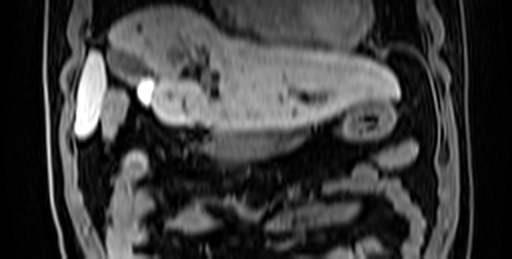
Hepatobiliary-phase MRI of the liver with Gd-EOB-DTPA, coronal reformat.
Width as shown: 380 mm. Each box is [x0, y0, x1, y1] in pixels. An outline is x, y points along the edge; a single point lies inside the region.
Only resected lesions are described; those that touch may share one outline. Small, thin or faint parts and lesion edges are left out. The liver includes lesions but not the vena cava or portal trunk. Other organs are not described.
Liver: [74, 49, 107, 133] and [108, 4, 401, 128]. The focal liver lesion occupies [162, 49, 189, 60], measuring 19 mm on this slice, hypointense to the surrounding liver.